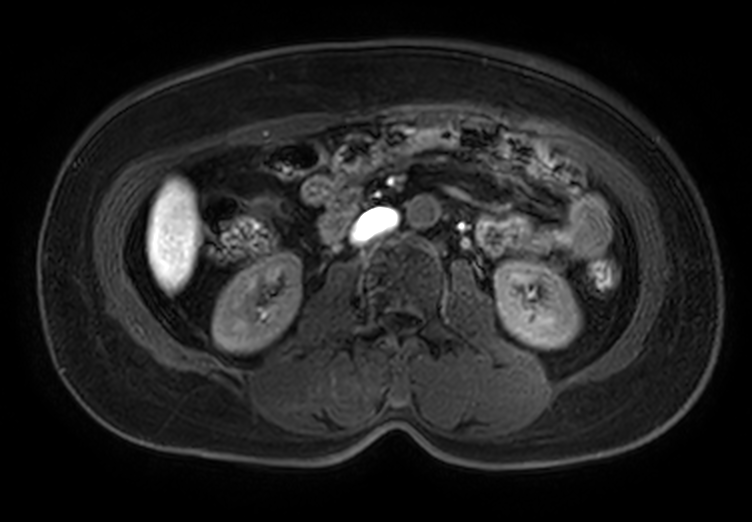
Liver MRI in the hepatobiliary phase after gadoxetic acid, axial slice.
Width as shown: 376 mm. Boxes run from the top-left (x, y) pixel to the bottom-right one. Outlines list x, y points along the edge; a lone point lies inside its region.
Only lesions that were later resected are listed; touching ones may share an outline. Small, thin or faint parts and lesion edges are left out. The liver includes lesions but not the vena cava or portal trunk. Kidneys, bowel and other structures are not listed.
The liver lies at (150, 182) to (195, 289). Right back muscle group (paraspinal): (252, 348) to (385, 431). The left back muscle group (paraspinal) occupies (412, 350) to (549, 429).